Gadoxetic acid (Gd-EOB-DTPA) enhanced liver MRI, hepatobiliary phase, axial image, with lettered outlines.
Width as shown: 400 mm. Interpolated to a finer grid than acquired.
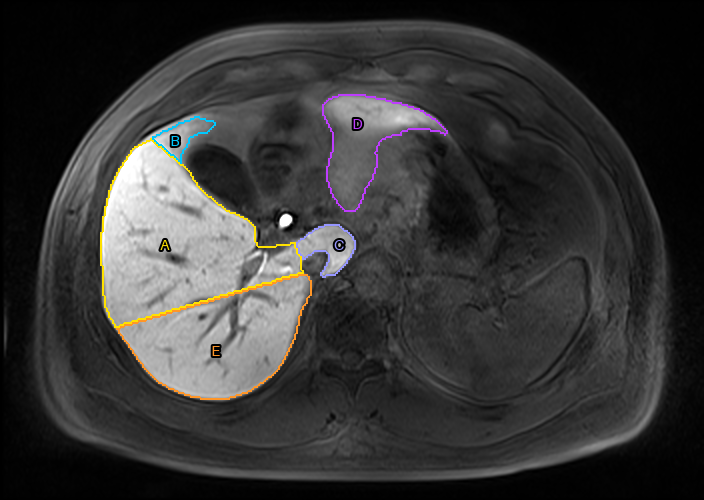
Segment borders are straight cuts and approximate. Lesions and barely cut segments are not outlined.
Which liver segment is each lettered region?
A: segment V
B: segment IV
C: segment I
D: segment III
E: segment VI